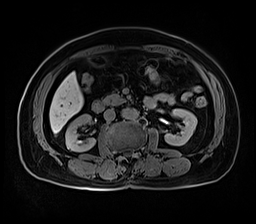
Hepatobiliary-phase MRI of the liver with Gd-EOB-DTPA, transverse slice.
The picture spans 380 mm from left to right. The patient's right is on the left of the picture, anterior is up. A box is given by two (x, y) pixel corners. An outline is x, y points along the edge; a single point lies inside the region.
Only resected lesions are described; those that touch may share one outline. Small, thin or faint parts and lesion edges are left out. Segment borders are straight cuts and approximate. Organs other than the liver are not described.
S5 is seen at outline (72, 72) (74, 72) (75, 74) (76, 82) (82, 97) (82, 104) (81, 105) (51, 105) (53, 97) (57, 89) (61, 84) (61, 83) (66, 78) (66, 77). S6 is seen at outline (51, 106) (81, 106) (78, 111) (74, 113) (65, 122) (65, 123) (58, 131) (54, 132) (51, 127) (51, 123) (50, 122) (50, 108).